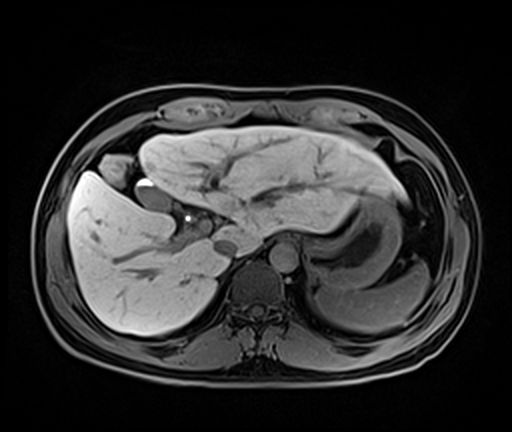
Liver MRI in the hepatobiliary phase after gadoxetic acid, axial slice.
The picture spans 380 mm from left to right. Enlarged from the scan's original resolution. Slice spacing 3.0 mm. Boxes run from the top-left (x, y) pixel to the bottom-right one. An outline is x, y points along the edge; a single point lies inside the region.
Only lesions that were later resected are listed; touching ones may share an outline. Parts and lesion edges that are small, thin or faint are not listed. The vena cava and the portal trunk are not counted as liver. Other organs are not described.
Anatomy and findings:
- Liver: (68, 124) to (413, 335)
- Spleen: outline 420,262 425,264 427,283 419,301 399,325 383,331 356,331 332,321 318,309 316,294 322,288 336,294 365,294 385,290 390,284 417,268
- Lesion: (144, 162) to (155, 169); 9 mm across on this slice